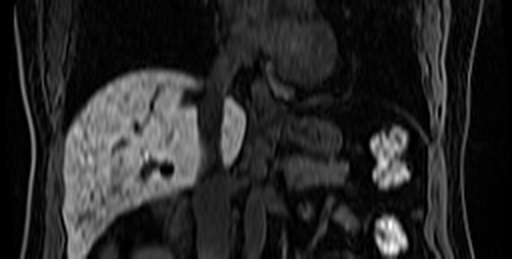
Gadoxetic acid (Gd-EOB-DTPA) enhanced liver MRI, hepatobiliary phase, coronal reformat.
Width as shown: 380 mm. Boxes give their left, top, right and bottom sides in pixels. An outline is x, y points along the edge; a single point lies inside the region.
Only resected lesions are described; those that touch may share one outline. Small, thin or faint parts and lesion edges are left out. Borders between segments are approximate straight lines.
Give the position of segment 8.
left=66, top=69, right=197, bottom=149.
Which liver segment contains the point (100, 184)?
Segment 5.
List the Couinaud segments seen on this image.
Segments 1, 5 and 8.